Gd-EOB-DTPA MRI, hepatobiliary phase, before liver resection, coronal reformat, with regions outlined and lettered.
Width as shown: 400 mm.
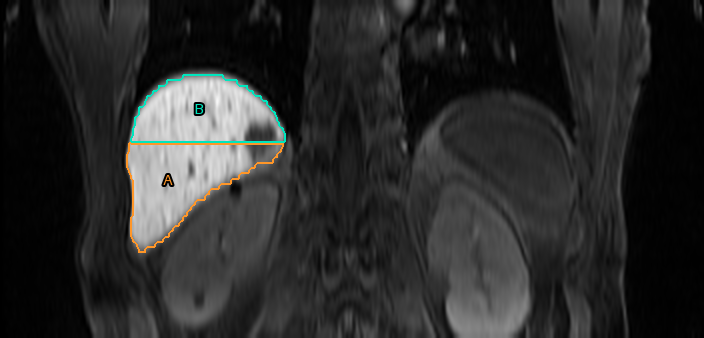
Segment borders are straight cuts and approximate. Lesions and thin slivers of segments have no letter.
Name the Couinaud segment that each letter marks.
A: Couinaud segment VI
B: Couinaud segment VII